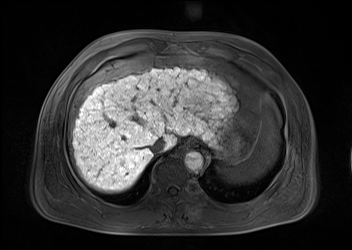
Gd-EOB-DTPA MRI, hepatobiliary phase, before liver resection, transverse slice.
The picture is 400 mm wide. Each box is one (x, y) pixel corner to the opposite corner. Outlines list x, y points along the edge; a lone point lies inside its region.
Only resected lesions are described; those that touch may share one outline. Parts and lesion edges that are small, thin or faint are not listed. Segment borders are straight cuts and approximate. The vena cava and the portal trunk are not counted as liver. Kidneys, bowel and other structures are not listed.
The liver lies at (73, 67) to (238, 192). The spleen is seen at outline 267,113 272,114 273,122 278,132 278,144 275,147 270,163 256,176 243,178 242,180 231,178 226,171 243,164 256,151 263,133.
No lesion that was later resected is cut by this slice.